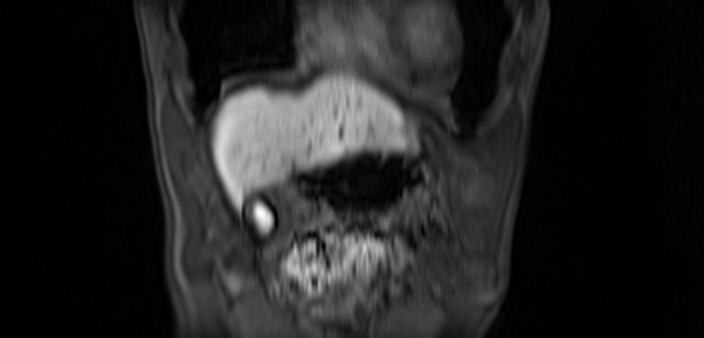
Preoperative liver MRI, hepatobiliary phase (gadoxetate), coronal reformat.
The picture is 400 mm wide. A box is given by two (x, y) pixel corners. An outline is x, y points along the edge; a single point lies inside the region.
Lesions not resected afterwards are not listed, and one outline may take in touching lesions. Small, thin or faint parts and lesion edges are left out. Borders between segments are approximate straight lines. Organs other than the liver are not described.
{"segment 2": "outline (348, 74) (356, 74) (359, 79) (366, 79) (369, 85) (377, 85) (385, 95) (400, 100) (403, 106) (410, 106) (413, 111) (424, 111) (427, 120) (318, 120) (327, 106) (336, 106) (339, 100) (346, 98) (352, 83)", "segment 3": "(294, 121)-(423, 173)", "segment 4": "outline (325, 69) (347, 74) (351, 83) (345, 98) (327, 105) (309, 128) (313, 141) (295, 149) (291, 178) (251, 184) (238, 209) (216, 172) (212, 151) (210, 127) (218, 125) (214, 117) (224, 104) (220, 96) (242, 85) (300, 95)", "focal liver lesion": "(404, 111)-(427, 120); located in segment 2; measuring 14 mm on this slice; hypointense to the surrounding liver"}